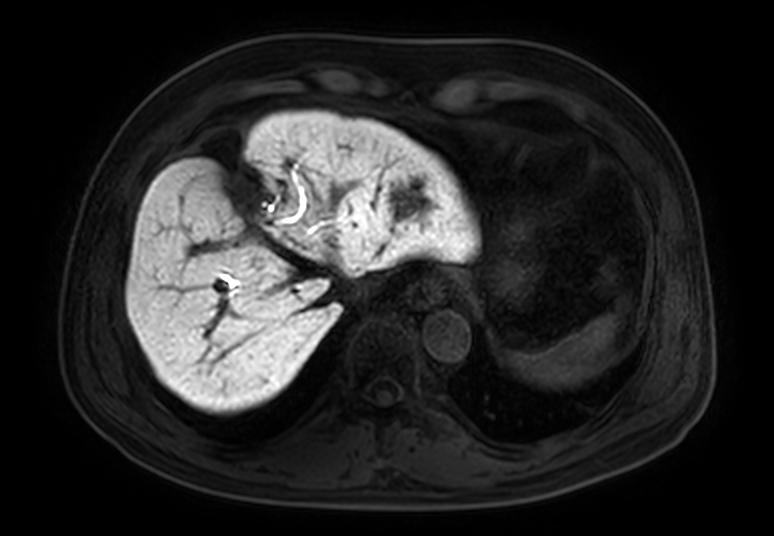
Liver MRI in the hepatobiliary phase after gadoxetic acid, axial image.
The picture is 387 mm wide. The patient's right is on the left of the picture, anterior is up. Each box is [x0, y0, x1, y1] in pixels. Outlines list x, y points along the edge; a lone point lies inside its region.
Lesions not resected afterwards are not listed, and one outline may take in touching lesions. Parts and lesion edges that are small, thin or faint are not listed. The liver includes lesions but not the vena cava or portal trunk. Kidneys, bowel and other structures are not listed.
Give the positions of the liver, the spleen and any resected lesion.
Liver: [128, 112, 475, 411]. The spleen occupies outline 620,300 631,306 631,315 607,357 587,375 576,377 575,381 536,381 524,377 510,363 514,352 535,358 536,354 551,352 560,342 583,334 590,324 609,316. The liver lesion is seen at [382, 172, 441, 237], measuring 37 mm on this slice.